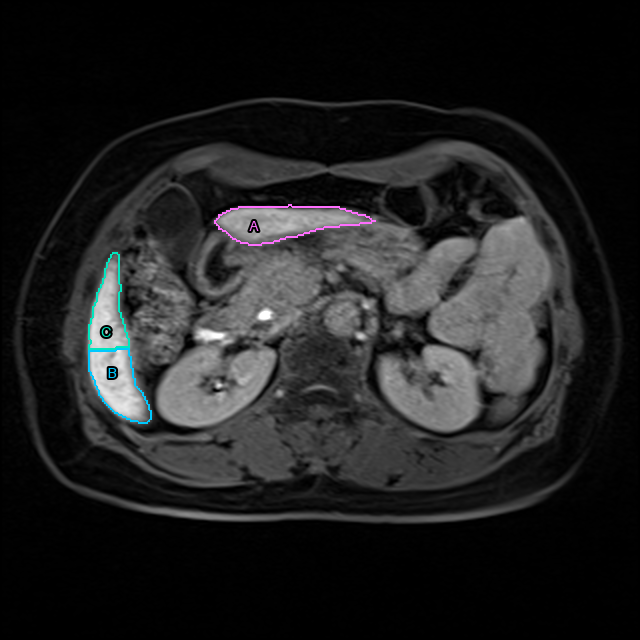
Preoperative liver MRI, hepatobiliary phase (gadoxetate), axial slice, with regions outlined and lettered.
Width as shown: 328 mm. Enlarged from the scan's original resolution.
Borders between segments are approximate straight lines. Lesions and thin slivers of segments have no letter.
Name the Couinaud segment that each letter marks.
A: segment III
B: segment VI
C: segment V